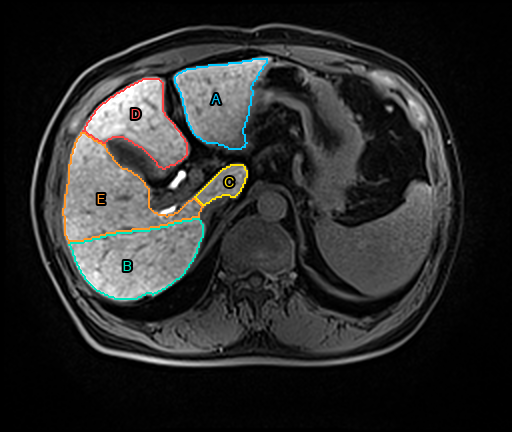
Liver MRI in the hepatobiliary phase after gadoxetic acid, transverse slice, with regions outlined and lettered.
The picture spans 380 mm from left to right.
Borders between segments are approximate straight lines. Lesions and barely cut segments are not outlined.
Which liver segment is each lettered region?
A: segment III
B: segment VI
C: segment I
D: segment IV
E: segment V